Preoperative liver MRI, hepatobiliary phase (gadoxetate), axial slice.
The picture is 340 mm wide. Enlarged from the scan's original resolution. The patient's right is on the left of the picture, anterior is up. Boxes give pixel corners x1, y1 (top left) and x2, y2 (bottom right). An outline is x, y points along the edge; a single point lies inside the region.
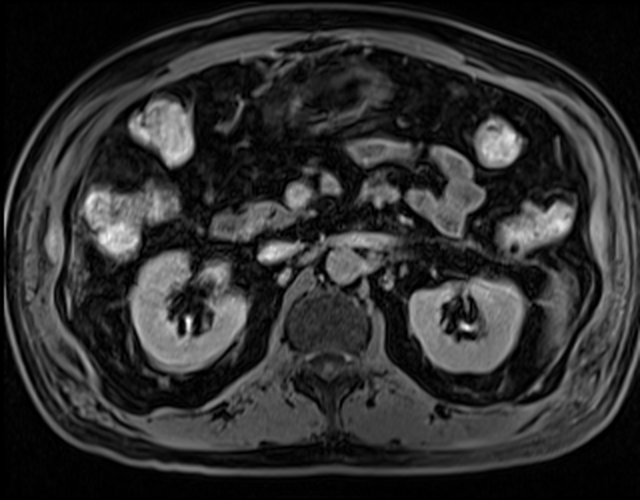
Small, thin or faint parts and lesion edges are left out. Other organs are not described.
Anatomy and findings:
- Right paraspinal muscle group: x1=152 y1=384 x2=323 y2=445
- Left paraspinal muscle group: x1=342 y1=382 x2=513 y2=443